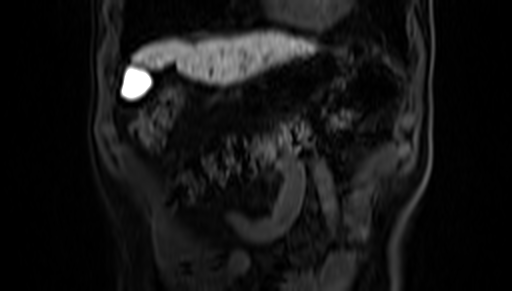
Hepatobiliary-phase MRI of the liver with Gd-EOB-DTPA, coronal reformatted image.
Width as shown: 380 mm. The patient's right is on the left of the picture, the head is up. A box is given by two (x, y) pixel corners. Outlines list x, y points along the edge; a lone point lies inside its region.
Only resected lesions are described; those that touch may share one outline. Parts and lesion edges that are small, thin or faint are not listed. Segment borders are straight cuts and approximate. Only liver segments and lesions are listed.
Segment 2: outline (243, 32) (286, 32) (288, 36) (300, 36) (302, 40) (308, 40) (313, 45) (313, 51) (306, 52) (304, 56) (180, 55) (183, 40) (186, 44) (195, 44) (197, 40) (213, 40) (215, 36) (241, 36). Segment 3 lies at outline (179, 56) (287, 59) (282, 60) (280, 64) (268, 64) (260, 72) (254, 72) (244, 80) (235, 80) (232, 84) (207, 84) (204, 80) (195, 80) (193, 76) (181, 72) (176, 63) (176, 57). Segment 4 lies at outline (157, 40) (181, 41) (181, 51) (175, 57) (175, 63) (164, 64) (162, 68) (151, 68) (149, 64) (139, 64) (134, 59) (136, 53) (140, 49) (144, 49) (147, 44) (155, 44).